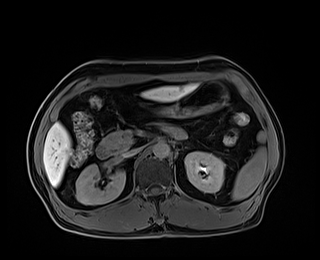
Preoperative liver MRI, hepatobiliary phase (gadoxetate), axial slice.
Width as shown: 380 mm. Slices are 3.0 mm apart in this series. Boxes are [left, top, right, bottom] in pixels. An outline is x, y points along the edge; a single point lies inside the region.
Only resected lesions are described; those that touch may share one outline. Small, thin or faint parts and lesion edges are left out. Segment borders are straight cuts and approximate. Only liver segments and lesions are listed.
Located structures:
- Couinaud segment III: outline 193,82 197,82 199,85 197,85 192,91 182,97 172,101 161,101 150,99 142,97 140,95 140,93 142,91 146,91 156,87 183,86
- Couinaud segment V: outline 58,120 63,125 69,136 69,156 44,154 46,136 51,129 51,127 53,126
- Couinaud segment VI: outline 43,155 68,157 68,165 65,169 62,182 58,188 53,186 49,180 43,162
No resected lesion lies on this slice.